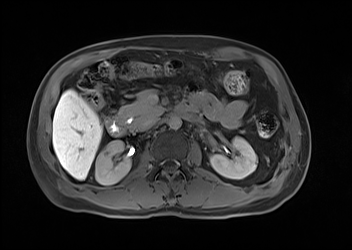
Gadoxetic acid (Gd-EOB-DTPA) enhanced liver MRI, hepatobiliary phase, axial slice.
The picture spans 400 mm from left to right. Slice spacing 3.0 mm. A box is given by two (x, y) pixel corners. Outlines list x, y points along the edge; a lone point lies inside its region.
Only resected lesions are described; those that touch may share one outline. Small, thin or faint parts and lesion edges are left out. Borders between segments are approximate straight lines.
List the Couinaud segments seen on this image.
S5 and S6.
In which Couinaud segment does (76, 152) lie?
S6.
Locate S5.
Outline (68, 89) (75, 92) (94, 111) (102, 127) (102, 133) (53, 133) (53, 117) (57, 104) (61, 95).
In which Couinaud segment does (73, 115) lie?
S5.